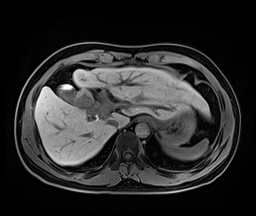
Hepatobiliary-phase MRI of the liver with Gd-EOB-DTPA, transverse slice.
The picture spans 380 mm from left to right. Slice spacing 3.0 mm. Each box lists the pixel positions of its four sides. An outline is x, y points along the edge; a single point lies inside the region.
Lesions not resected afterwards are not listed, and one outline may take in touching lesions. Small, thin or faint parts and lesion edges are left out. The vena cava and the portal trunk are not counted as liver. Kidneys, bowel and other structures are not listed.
{"liver": "box left=35, top=66, right=211, bottom=164", "spleen": "outline (204, 139) (208, 140) (208, 144) (203, 153) (196, 159) (180, 159) (178, 157) (171, 155) (165, 149) (166, 148) (191, 148)", "lesion": "outline (83, 94) (85, 94) (88, 97) (92, 98) (95, 102) (99, 102) (100, 106) (96, 111) (95, 114) (90, 114) (86, 111) (85, 109) (82, 109) (78, 107) (77, 99) (79, 98); measuring 37 mm on this slice; hypointense to the surrounding liver"}